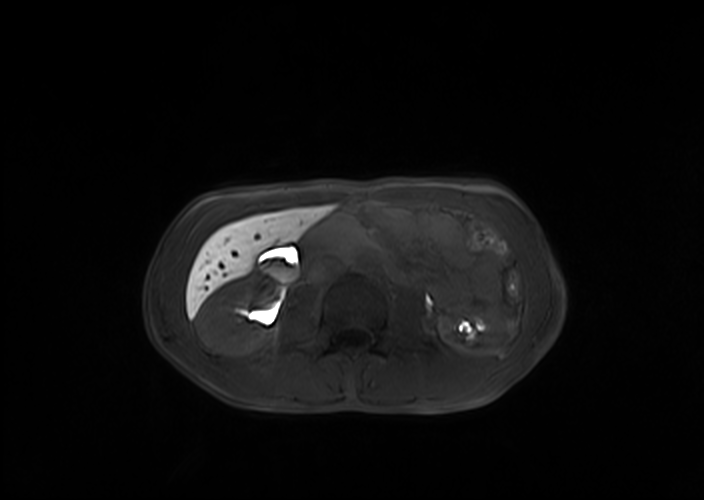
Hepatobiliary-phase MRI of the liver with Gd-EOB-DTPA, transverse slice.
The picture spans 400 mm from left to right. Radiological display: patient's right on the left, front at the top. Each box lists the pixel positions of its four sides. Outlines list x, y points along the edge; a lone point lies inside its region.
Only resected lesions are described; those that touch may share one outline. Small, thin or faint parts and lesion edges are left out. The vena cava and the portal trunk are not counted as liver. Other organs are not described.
{"liver": "outline (320, 204) (339, 205) (297, 243) (270, 245) (264, 249) (251, 262) (247, 275) (224, 281) (203, 300) (193, 319) (186, 315) (188, 276) (202, 246) (218, 230) (242, 218) (269, 218) (282, 210)", "right paraspinal muscle group": "(316, 380)", "left paraspinal muscle group": "(424, 377)"}
No resected lesion lies on this slice.